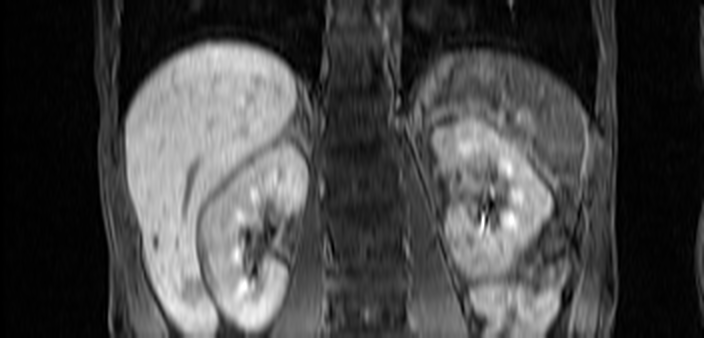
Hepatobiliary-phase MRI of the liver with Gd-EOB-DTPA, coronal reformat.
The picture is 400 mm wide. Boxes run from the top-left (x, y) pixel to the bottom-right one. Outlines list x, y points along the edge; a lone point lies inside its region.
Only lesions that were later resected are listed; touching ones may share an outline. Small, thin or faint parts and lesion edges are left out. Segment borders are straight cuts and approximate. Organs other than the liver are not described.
Segment V (right anterior section, inferior): outline 126,132 163,132 162,136 147,138 149,143 155,143 155,278 159,281 156,285 144,262 144,228 128,188. Segment VI (right posterior section, inferior): outline 164,132 275,132 272,142 247,152 244,163 218,179 217,188 197,207 197,267 219,318 213,337 184,337 166,315 156,289 160,283 156,278 156,143 148,138 162,137. Segment VII (right posterior section, superior) occupies outline 235,37 273,48 293,70 297,88 287,125 278,131 149,126 148,112 164,109 164,85 148,80 170,67 172,54 189,42 232,42. Segment VIII (right anterior section, superior) is seen at outline 163,58 171,58 169,67 159,68 157,77 147,80 149,85 163,85 163,109 147,112 147,125 162,127 163,131 125,131 126,112 138,85 144,83 146,75 150,74. The focal liver lesion occupies outline 189,264 195,270 195,273 193,276 193,283 192,284 185,284 182,270 186,269, located in segment VI, 12 mm across on this slice.